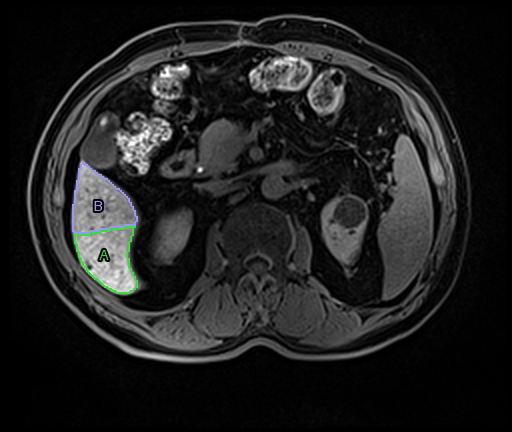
Preoperative liver MRI, hepatobiliary phase (gadoxetate), axial slice, with regions outlined and lettered.
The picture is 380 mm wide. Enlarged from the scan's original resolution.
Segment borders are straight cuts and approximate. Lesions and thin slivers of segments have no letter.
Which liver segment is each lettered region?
A: S6
B: S5